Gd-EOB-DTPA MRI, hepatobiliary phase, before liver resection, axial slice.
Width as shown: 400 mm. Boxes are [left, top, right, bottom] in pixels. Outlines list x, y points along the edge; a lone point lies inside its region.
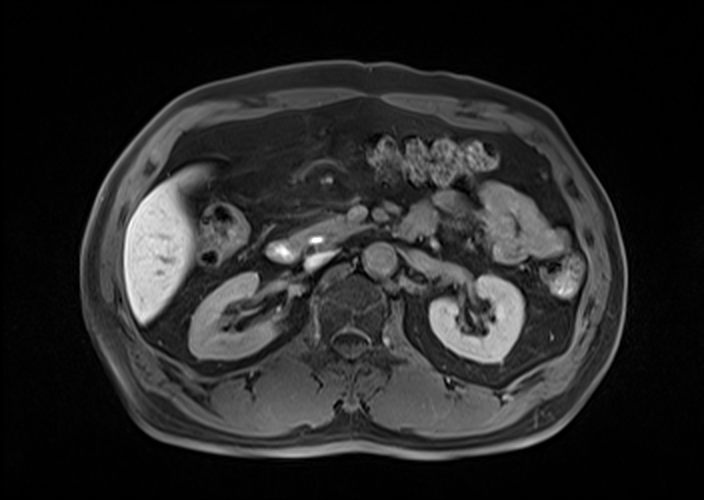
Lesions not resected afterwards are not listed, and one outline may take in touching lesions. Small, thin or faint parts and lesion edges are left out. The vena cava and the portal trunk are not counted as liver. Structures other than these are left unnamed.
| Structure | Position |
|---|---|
| liver | [124, 176, 191, 323] |
| right paraspinal muscle group | [212, 360, 341, 429] |
| left paraspinal muscle group | [358, 366, 499, 431] |
This slice passes through no resected lesion.